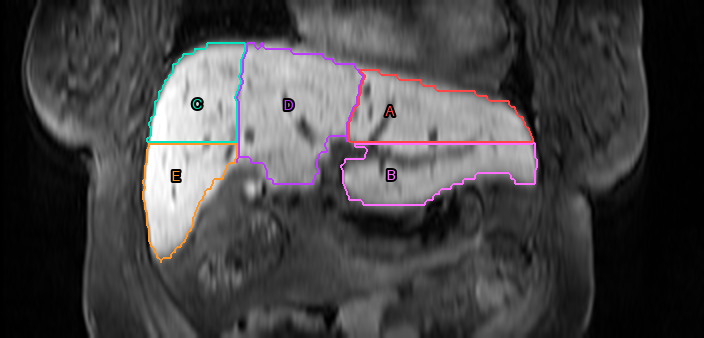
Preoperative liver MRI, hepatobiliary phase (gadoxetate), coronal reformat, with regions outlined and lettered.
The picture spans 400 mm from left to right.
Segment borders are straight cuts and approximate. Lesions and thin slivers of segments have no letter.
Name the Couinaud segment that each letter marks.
A: segment II (left lateral section, superior)
B: segment III (left lateral section, inferior)
C: segment VIII (right anterior section, superior)
D: segment IV (left medial section)
E: segment V (right anterior section, inferior)